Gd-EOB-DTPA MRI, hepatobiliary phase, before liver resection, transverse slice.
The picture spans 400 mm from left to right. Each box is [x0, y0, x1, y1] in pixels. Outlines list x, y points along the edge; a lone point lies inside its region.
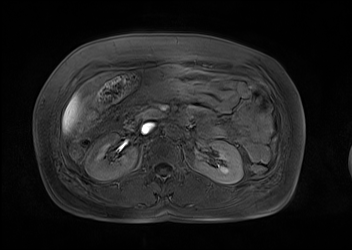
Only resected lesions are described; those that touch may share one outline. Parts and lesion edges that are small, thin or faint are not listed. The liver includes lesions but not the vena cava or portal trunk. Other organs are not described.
Located structures:
- Liver: [62, 96, 79, 131]
- Right paraspinal muscle group (erector spinae): (133, 192)
- Left paraspinal muscle group (erector spinae): (194, 192)